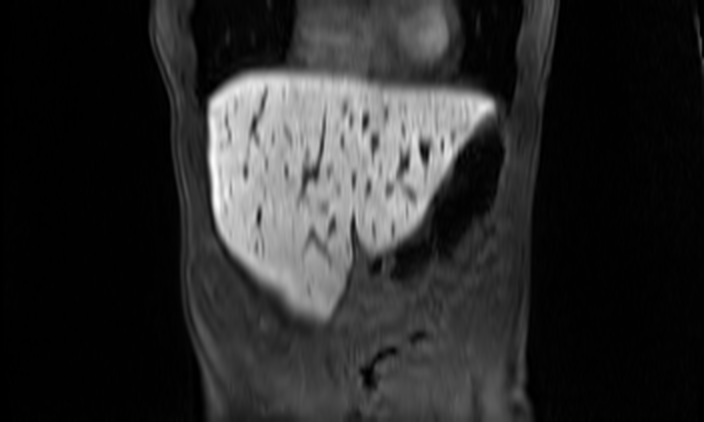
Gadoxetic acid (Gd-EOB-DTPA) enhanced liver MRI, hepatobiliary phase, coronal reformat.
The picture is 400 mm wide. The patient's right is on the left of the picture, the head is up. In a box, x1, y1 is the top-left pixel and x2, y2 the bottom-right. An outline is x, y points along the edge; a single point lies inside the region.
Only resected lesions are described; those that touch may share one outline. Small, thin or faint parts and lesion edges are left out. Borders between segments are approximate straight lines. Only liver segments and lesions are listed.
Segment II lies at outline 353,79 404,79 406,84 468,84 471,90 490,95 493,109 480,126 473,127 471,141 461,143 449,173 356,173 352,156 354,138 348,125. Segment III is seen at outline 353,174 449,174 449,177 427,207 423,217 425,225 419,226 414,236 407,236 398,247 389,247 386,252 367,252 358,241 352,214 356,199 352,193. Segment IV occupies outline 278,69 321,69 351,80 355,257 343,299 326,321 297,321 286,296 272,294 262,267 268,251 262,180 282,151 290,114. Segment V: outline 210,174 269,174 261,180 267,186 265,220 261,222 267,233 267,251 261,254 261,267 269,275 264,284 252,283 254,275 236,262 216,230 210,209 214,204. Segment VIII occupies outline 246,69 277,69 289,112 287,125 281,133 281,151 270,173 207,173 204,138 208,133 204,112 208,109 208,91 218,90 233,74 244,74.
No resected lesion lies on this slice.